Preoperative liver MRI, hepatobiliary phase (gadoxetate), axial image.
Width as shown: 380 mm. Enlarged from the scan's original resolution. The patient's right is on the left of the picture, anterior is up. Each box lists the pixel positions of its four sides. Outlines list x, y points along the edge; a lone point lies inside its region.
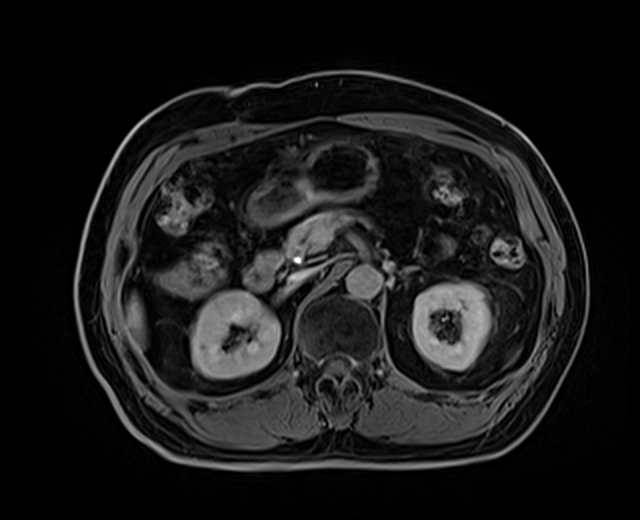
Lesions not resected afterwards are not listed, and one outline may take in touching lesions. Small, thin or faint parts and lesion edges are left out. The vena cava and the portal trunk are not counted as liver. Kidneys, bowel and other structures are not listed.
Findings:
- Right back muscle group (paraspinal): outline (292, 388) (299, 388) (310, 404) (315, 404) (318, 396) (329, 396) (333, 404) (321, 416) (325, 427) (309, 439) (286, 437) (273, 447) (236, 445) (216, 437) (196, 419) (198, 414) (219, 414) (271, 402)
- Left back muscle group (paraspinal): outline (382, 388) (405, 392) (410, 398) (432, 406) (481, 404) (487, 415) (473, 429) (443, 439) (418, 441) (393, 435) (368, 435) (358, 429) (358, 412) (348, 407) (348, 396) (361, 390) (369, 405) (373, 406) (376, 392)
This slice passes through no resected lesion.